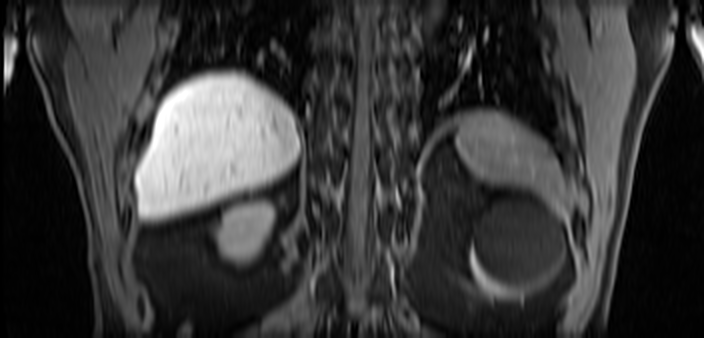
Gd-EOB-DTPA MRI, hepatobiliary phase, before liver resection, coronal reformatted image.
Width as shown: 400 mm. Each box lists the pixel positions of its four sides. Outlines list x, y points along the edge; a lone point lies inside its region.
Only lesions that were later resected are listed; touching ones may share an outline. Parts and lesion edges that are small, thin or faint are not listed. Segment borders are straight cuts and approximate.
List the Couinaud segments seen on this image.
Segments 6 and 7.
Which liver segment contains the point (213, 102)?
Segment 7.
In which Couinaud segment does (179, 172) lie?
Segment 6.